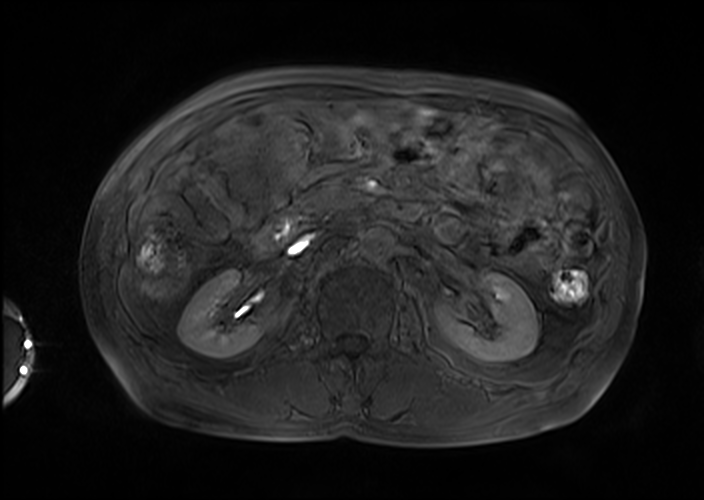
Liver MRI in the hepatobiliary phase after gadoxetic acid, axial image.
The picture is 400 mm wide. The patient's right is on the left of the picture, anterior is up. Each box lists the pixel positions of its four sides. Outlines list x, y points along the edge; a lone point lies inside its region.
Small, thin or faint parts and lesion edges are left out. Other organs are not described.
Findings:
- Right paraspinal musculature: (269, 396)
- Left paraspinal musculature: (433, 401)